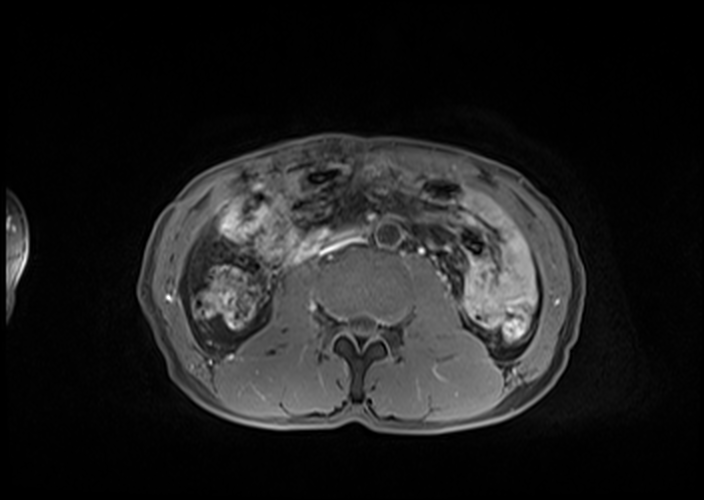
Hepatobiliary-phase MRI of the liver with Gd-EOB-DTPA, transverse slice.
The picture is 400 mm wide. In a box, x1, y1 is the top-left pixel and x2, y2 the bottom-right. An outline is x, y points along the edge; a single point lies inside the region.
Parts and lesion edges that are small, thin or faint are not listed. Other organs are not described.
The right paraspinal muscle group (erector spinae) lies at x1=218 y1=332 x2=349 y2=415. Left paraspinal muscle group (erector spinae): x1=366 y1=340 x2=499 y2=419.